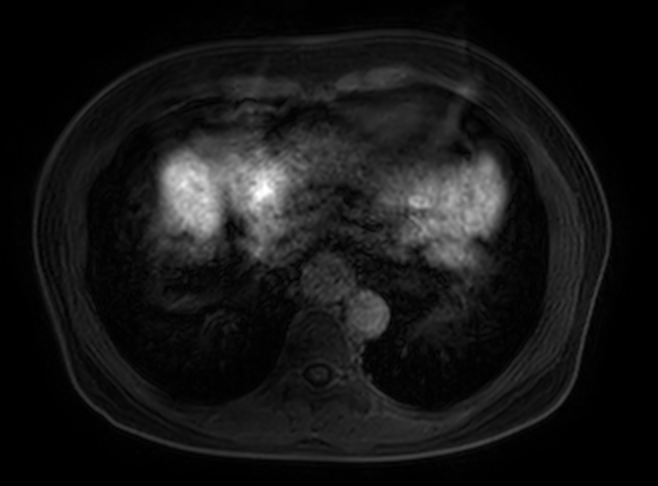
Gd-EOB-DTPA MRI, hepatobiliary phase, before liver resection, transverse slice.
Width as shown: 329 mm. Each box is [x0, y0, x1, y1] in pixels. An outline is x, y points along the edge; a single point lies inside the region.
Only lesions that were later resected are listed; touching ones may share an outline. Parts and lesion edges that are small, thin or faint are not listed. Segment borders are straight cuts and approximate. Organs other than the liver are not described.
{"segment II": "outline 276,146 291,150 299,158 303,168 301,185 291,200 291,215 293,216 291,223 and box [392, 150, 507, 273]", "segment IV": "outline 238,136 253,136 275,146 289,216 289,229 279,251 240,225 235,215 224,213 162,167 178,148 208,138", "segment VIII": "outline 160,168 167,170 225,214 219,233 211,241 188,245 170,233 160,211 and outline 236,222 240,226 243,226 248,232 257,236 260,240 263,240 277,253 273,257 270,257 263,265 250,261 240,249"}
No lesion that was later resected is cut by this slice.